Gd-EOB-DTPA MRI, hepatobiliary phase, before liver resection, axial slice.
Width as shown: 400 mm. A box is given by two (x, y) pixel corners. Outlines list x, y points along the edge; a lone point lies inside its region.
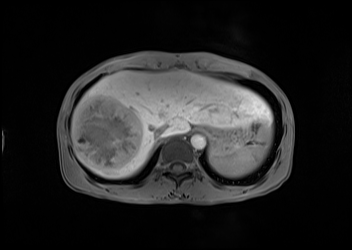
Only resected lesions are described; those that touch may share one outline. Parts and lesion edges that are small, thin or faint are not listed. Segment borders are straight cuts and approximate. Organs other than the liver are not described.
Segment 1: outline (173, 118) (181, 118) (186, 120) (188, 122) (188, 125) (190, 128) (189, 131) (181, 134) (172, 135) (171, 136) (162, 136) (160, 135) (160, 134) (161, 134) (167, 128) (168, 122). Segment 2: outline (198, 75) (253, 92) (268, 106) (272, 115) (271, 123) (261, 119) (255, 119) (247, 125) (228, 127) (212, 124) (193, 124) (184, 118) (175, 117). Segment 4 lies at outline (124, 71) (146, 73) (177, 71) (197, 76) (181, 103) (177, 113) (169, 120) (120, 73). Segment 7 occupies outline (88, 93) (152, 126) (152, 146) (141, 164) (134, 170) (119, 176) (101, 175) (96, 173) (77, 157) (72, 138) (73, 112) (82, 98). Segment 8 is seen at outline (118, 73) (168, 121) (159, 125) (151, 125) (89, 92) (90, 89) (97, 82). The focal liver lesion occupies outline (98, 95) (115, 98) (122, 105) (130, 109) (140, 123) (141, 134) (136, 152) (127, 164) (117, 169) (106, 169) (95, 166) (87, 161) (77, 149) (75, 130) (78, 108) (84, 101), in segment 7, longest diameter 88 mm here, darker than the surrounding parenchyma.